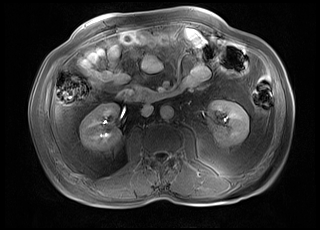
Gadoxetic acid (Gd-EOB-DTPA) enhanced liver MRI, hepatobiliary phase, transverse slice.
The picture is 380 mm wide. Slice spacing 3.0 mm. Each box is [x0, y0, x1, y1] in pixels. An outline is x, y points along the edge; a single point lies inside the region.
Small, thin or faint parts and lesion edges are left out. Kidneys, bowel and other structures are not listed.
The right paraspinal muscle group (erector spinae) lies at outline 138,170 150,170 156,175 156,183 151,186 151,192 149,194 134,198 119,198 107,196 94,188 94,184 97,181 123,177. Left paraspinal muscle group (erector spinae): outline 182,166 189,168 199,174 219,178 228,184 228,188 223,192 205,196 180,196 173,193 169,190 169,184 165,179 165,175 169,169 176,169.